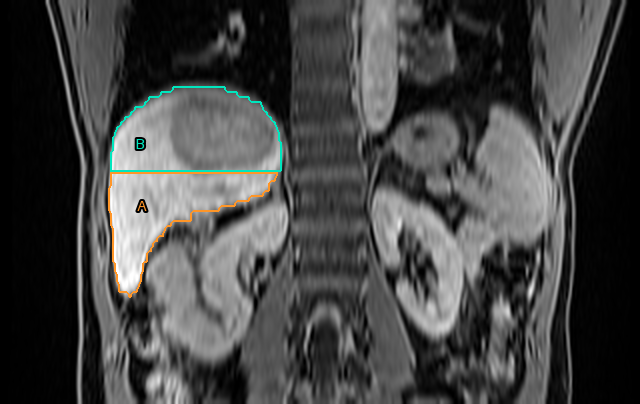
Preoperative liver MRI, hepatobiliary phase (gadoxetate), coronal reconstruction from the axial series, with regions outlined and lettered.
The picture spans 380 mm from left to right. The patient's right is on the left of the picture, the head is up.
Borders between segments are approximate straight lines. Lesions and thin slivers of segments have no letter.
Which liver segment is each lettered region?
A: segment 6
B: segment 7